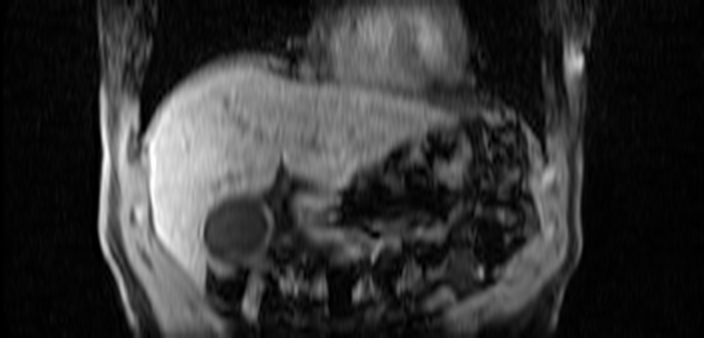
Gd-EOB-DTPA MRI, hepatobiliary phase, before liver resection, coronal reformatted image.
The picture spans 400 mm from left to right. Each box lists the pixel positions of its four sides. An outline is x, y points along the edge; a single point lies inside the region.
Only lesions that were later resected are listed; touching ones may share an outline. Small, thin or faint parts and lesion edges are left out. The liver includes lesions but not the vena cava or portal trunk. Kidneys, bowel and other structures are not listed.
Liver: outline (223, 53) (270, 53) (281, 61) (263, 67) (293, 85) (369, 85) (424, 100) (450, 111) (453, 120) (439, 120) (420, 136) (405, 136) (383, 157) (357, 168) (344, 184) (305, 179) (279, 163) (259, 194) (233, 194) (211, 205) (199, 233) (205, 278) (203, 289) (196, 289) (194, 276) (154, 225) (148, 133) (178, 85).